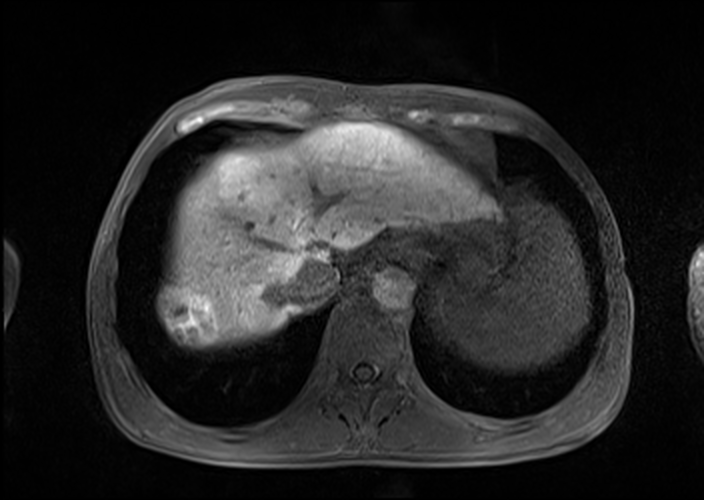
Hepatobiliary-phase MRI of the liver with Gd-EOB-DTPA, axial slice.
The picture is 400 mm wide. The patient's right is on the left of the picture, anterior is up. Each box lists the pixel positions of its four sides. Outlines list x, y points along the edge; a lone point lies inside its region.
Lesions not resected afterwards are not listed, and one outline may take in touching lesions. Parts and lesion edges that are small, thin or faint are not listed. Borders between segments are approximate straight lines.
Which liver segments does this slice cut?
S1, S2, S4, S7 and S8.
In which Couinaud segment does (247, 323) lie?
S7.
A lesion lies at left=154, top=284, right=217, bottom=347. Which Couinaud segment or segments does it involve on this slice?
S8 with extension into S7.
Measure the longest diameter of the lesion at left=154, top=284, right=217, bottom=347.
About 44 mm.